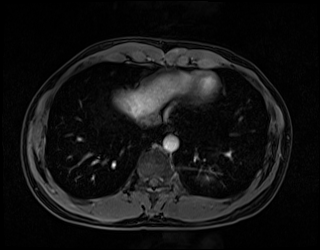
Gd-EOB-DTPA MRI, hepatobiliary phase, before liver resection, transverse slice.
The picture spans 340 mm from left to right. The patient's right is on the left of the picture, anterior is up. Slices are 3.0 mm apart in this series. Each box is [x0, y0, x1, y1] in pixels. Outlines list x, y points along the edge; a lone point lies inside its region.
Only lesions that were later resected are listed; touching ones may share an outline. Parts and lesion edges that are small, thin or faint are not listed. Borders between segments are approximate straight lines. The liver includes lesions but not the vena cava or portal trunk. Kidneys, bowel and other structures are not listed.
The liver lies at (137, 102).
No resected lesion lies on this slice.